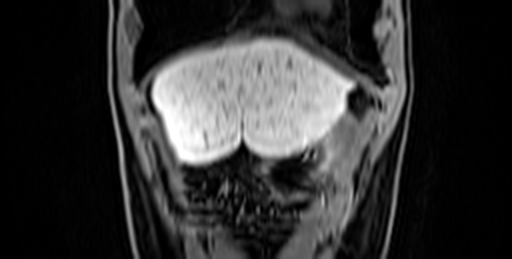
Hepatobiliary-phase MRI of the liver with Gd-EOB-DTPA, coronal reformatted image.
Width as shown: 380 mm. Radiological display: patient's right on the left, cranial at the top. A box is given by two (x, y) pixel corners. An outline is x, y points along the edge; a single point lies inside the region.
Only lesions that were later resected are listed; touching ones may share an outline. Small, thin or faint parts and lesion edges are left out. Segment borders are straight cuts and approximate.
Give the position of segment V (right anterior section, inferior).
(152, 93)-(185, 157).
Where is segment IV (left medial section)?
(180, 40)-(251, 161).
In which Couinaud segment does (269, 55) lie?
Segment II (left lateral section, superior).
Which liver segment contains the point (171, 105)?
Segment V (right anterior section, inferior).
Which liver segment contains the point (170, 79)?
Segment VIII (right anterior section, superior).
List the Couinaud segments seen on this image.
Segments II, III, IV, V and VIII.